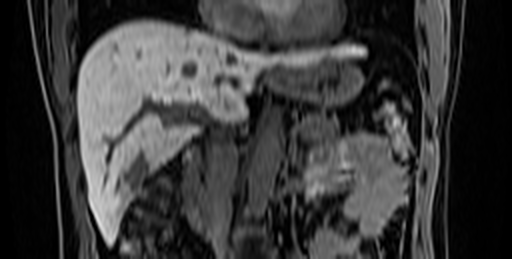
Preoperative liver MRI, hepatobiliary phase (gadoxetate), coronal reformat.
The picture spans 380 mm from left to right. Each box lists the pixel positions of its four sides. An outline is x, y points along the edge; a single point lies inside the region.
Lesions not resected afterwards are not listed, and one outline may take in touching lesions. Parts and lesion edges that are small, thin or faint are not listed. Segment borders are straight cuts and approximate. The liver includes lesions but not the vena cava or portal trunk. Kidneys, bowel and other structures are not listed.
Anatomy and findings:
- Liver: outline (143, 16) (216, 36) (243, 53) (361, 45) (365, 55) (354, 60) (328, 56) (304, 68) (260, 68) (245, 94) (243, 120) (220, 120) (198, 100) (149, 100) (143, 108) (156, 113) (162, 125) (192, 125) (193, 132) (141, 183) (110, 245) (88, 201) (78, 78) (86, 53) (105, 32)
- Focal liver lesion: left=122, top=162, right=149, bottom=193; located in Couinaud segment V; longest diameter 26 mm here; hypointense to the surrounding liver